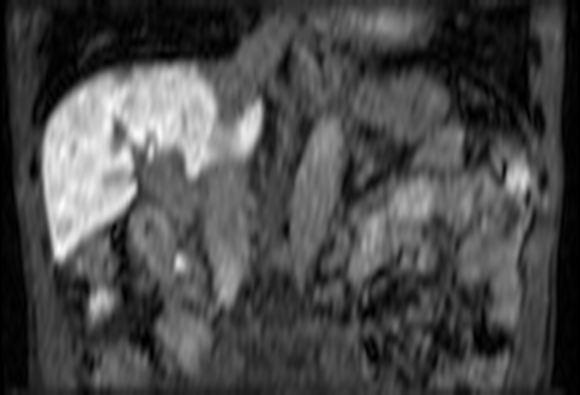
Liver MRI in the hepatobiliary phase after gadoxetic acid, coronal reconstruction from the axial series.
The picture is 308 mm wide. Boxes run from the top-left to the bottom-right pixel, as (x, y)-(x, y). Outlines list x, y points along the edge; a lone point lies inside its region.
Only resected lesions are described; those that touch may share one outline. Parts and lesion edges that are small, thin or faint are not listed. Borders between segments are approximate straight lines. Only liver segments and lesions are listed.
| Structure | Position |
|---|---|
| S1 | outline (255, 99) (261, 106) (261, 130) (247, 156) (217, 157) (214, 164) (207, 164) (204, 170) (187, 170) (186, 146) (191, 138) (198, 136) (209, 118) (215, 112) (221, 125) (234, 125) |
| S5 | (42, 165)-(139, 256) |
| S8 | (42, 59)-(215, 164) |
| focal liver lesion | (108, 66)-(133, 85); in S8; 16 mm across on this slice; darker than the surrounding parenchyma |